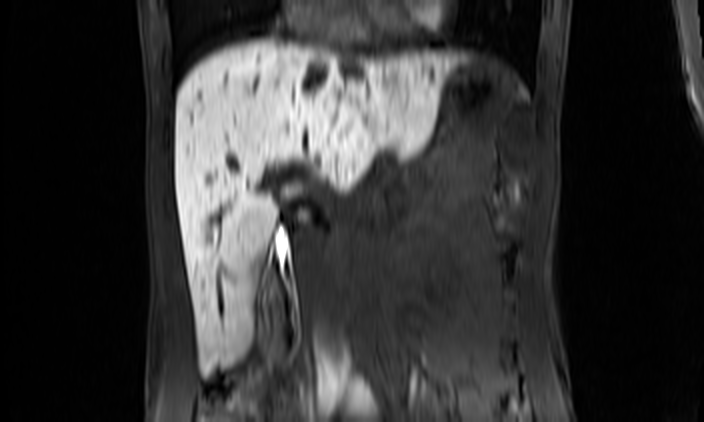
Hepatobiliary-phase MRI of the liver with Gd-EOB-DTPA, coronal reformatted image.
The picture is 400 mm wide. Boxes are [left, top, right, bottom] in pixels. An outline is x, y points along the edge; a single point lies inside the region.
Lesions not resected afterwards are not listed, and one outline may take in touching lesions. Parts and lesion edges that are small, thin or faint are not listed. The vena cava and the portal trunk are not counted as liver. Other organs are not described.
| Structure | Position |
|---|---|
| liver | outline 231,42 280,42 297,53 345,58 471,56 447,69 424,152 408,163 381,152 350,194 335,194 319,178 297,225 275,228 251,307 249,352 226,368 216,364 205,379 196,362 178,220 172,96 195,63 |
| spleen | [508, 121, 529, 167] |